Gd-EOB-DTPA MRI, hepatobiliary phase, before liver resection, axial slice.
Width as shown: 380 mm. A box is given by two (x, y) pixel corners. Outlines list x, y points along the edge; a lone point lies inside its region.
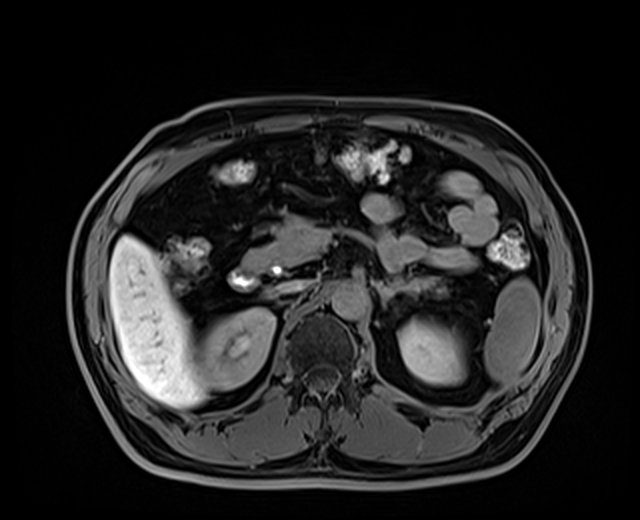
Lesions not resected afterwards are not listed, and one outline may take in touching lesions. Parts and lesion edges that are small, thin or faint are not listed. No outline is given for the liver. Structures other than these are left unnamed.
{"spleen": "outline (516, 282) (529, 284) (537, 296) (537, 337) (523, 367) (511, 379) (496, 379) (486, 365) (486, 342) (488, 334) (494, 331) (502, 296)", "right back muscle group (paraspinal)": "outline (280, 396) (289, 400) (285, 413) (290, 418) (308, 406) (317, 410) (315, 433) (304, 431) (305, 447) (295, 453) (261, 459) (224, 457) (200, 451) (186, 439) (188, 432) (201, 432) (208, 426) (215, 426) (219, 434)", "left back muscle group (paraspinal)": "outline (364, 398) (381, 400) (420, 432) (425, 432) (434, 422) (461, 422) (469, 430) (469, 441) (447, 453) (407, 459) (350, 453) (342, 447) (342, 438) (328, 425) (330, 410) (347, 408) (359, 414)"}